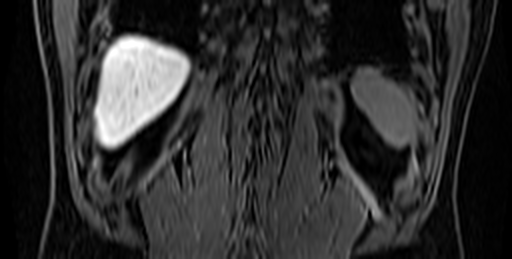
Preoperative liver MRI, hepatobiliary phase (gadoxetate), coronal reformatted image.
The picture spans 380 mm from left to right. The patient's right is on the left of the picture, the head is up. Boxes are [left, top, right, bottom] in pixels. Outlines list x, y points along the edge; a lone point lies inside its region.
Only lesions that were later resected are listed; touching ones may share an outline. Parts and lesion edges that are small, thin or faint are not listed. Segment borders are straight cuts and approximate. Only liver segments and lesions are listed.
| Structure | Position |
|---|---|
| segment VI | outline 102,77 183,79 181,87 161,112 157,112 145,124 141,124 130,137 126,137 118,145 105,145 100,140 96,128 96,106 |
| segment VII | outline 123,36 144,36 146,40 152,40 155,45 165,45 167,49 175,49 187,61 185,75 102,76 104,61 112,45 117,40 121,40 |
No resected lesion lies on this slice.